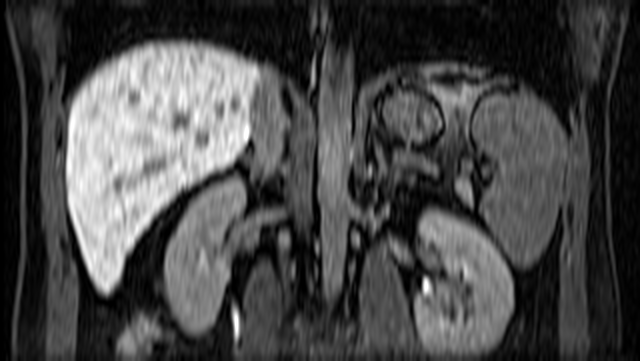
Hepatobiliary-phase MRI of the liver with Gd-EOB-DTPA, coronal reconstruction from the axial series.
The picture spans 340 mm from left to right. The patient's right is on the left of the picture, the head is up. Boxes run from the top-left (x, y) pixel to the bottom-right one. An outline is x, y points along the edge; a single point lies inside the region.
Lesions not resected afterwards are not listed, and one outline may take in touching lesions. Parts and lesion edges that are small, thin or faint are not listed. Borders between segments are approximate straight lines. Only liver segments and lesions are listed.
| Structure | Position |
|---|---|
| segment VI (right posterior section, inferior) | outline 69,129 247,130 247,139 232,163 213,168 201,179 193,179 190,185 183,185 168,202 161,204 125,255 115,286 110,292 101,292 88,269 70,212 66,184 |
| segment VII (right posterior section, superior) | (70, 39) to (255, 129) |